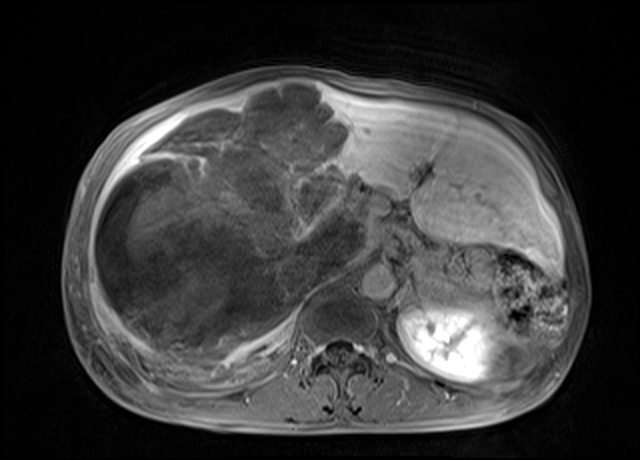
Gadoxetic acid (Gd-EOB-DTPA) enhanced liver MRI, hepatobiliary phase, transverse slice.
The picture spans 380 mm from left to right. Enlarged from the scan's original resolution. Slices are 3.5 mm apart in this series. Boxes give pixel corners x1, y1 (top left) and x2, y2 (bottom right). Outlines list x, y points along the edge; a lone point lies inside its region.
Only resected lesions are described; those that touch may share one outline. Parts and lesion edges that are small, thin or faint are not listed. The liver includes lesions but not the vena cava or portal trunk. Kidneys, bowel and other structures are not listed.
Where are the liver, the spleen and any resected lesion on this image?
Liver: outline 282,80 315,80 360,98 439,106 503,132 531,162 555,206 563,279 548,275 515,249 448,243 396,205 383,221 419,243 384,237 353,269 330,279 285,329 228,363 225,373 190,375 152,361 133,343 118,339 88,295 94,214 116,160 148,126 170,114. The spleen lies at outline 510,344 519,346 524,352 531,350 538,344 545,344 549,351 543,357 540,357 525,375 516,377 513,381 496,383 492,379 494,358 500,353 502,348. The focal liver lesion lies at box x1=94 y1=82 x2=395 y2=375, measuring 187 mm on this slice, darker than the surrounding parenchyma.